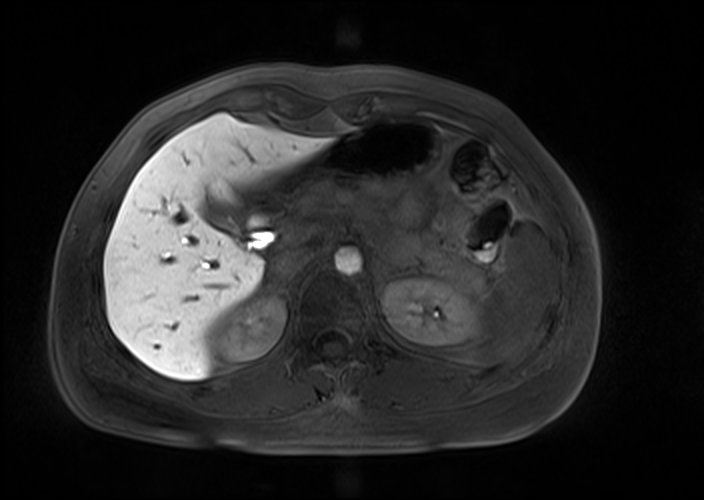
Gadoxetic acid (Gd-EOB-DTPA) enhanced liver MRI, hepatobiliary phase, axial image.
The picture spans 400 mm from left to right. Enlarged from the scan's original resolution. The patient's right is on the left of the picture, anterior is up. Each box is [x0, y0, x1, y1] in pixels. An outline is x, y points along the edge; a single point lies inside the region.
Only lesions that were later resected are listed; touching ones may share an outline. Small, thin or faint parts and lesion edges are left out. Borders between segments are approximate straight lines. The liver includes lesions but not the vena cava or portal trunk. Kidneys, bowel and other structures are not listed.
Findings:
- Liver: outline 218,110 248,124 265,124 302,138 337,139 305,161 234,187 229,197 205,192 199,206 203,221 229,236 236,248 255,256 261,262 261,273 249,293 209,322 203,334 205,375 178,379 144,363 114,333 108,319 104,254 124,198 148,158 172,136
- Spleen: [490, 224, 549, 343]
- Right paraspinal musculature: (268, 392)
- Left paraspinal musculature: (424, 385)
This slice passes through no resected lesion.